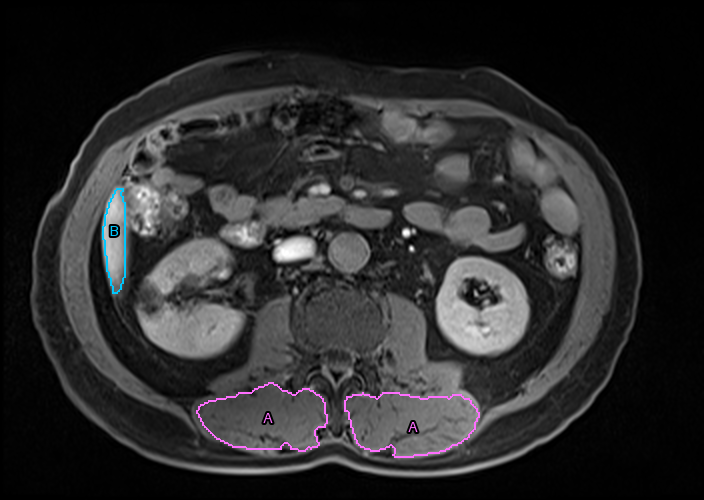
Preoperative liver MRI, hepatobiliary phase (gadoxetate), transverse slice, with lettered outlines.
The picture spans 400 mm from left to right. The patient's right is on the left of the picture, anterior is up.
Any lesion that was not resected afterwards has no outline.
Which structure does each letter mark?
A: paraspinal muscle group
B: liver